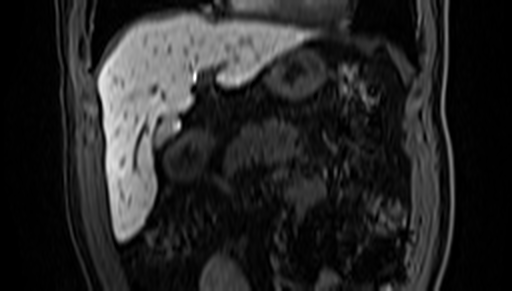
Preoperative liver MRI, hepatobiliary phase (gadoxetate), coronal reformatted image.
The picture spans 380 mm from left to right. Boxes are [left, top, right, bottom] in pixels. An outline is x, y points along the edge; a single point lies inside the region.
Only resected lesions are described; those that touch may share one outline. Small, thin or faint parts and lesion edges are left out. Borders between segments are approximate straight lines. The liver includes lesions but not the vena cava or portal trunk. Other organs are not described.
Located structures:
- Liver: outline 167,12 190,12 210,24 266,20 268,24 319,31 297,47 272,56 240,84 221,84 219,68 202,68 195,73 189,86 189,107 173,116 155,118 151,130 155,196 147,213 129,237 116,237 98,77 137,20
This slice passes through no resected lesion.